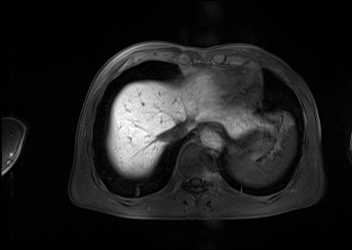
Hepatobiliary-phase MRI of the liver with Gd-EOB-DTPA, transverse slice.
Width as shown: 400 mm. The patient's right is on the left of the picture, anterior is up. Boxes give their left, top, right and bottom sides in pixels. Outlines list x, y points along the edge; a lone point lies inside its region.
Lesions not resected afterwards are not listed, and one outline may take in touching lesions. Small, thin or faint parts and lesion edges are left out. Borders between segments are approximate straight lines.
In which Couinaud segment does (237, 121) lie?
Segment II.
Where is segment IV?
Outline (201, 75) (209, 76) (216, 89) (198, 107) (192, 114) (192, 116) (187, 116) (183, 120) (177, 121) (134, 83) (156, 82) (179, 88).
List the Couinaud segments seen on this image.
Segments II, IV, VII and VIII.